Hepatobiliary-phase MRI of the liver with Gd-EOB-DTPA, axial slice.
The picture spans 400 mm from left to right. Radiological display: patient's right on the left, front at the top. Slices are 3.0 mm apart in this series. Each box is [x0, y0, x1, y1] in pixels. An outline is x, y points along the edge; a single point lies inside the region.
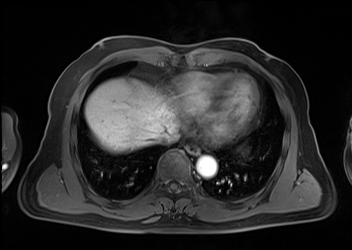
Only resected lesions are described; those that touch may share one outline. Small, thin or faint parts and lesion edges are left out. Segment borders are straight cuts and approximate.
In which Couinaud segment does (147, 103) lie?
Segment IV (left medial section).
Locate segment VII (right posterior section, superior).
[98, 141, 151, 152].
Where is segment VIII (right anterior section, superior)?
Outline 100,82 104,83 159,131 159,135 151,140 97,140 94,138 85,120 84,107 89,95 99,85.
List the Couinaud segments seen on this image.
Segments IV, VII and VIII.